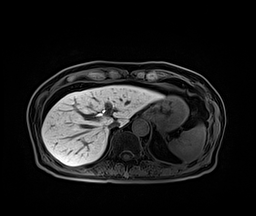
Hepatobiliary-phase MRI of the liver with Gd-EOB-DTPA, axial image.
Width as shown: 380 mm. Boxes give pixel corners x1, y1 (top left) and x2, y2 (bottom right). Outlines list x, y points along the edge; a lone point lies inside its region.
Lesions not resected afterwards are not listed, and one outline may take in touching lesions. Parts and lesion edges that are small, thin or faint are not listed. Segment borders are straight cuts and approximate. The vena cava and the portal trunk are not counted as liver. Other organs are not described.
The liver is seen at outline 114,85 146,89 162,95 162,97 137,110 122,126 113,114 115,108 111,103 107,102 103,109 86,115 86,118 91,121 97,121 101,117 112,120 106,126 108,133 101,154 92,161 78,165 66,164 55,157 47,148 42,136 45,118 52,107 68,94. The spleen lies at outline 197,125 202,125 204,128 203,143 199,152 192,159 185,160 170,151 168,147 170,142 178,140 184,131 189,131.
No lesion that was later resected is cut by this slice.